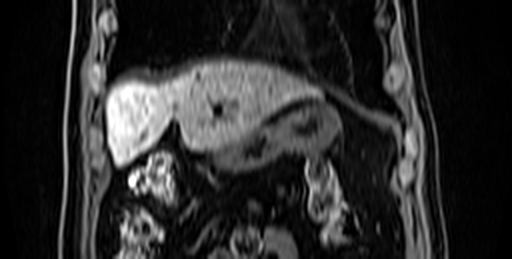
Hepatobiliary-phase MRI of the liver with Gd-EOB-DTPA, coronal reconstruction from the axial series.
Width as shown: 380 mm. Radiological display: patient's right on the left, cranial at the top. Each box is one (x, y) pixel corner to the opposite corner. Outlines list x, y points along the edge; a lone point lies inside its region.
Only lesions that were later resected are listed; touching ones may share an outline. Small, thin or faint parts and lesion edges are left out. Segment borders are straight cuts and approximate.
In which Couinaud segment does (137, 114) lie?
S4.
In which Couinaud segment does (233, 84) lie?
S2.
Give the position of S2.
Outline 214,61 255,61 257,65 271,65 273,69 283,69 285,73 300,77 309,85 314,85 321,95 301,96 298,100 291,100 289,104 283,104 281,108 276,109 192,108 210,79.
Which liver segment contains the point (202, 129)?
S3.
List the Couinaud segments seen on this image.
S2, S3 and S4.
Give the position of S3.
Outline 185,109 274,109 275,112 265,116 257,128 253,128 246,137 240,137 230,145 222,145 220,149 191,149 182,136 178,120.